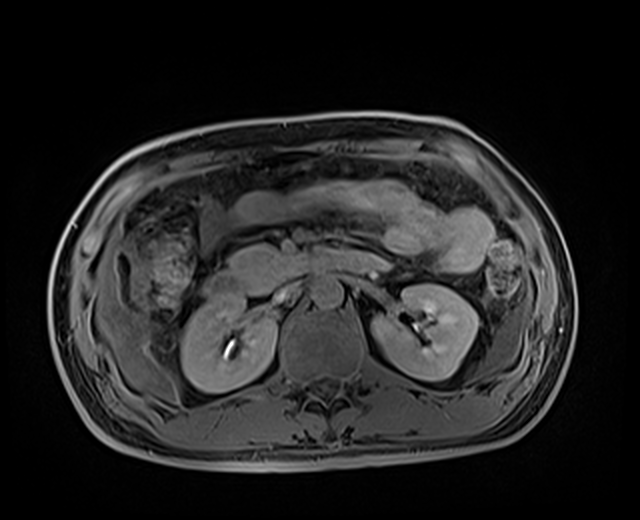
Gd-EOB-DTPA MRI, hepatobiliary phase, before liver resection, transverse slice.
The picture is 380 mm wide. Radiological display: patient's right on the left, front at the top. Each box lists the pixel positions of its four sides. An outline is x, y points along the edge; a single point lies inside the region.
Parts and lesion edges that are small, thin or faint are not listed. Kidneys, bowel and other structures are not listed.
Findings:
- Right paraspinal musculature: outline (258, 400) (287, 402) (284, 418) (319, 418) (321, 443) (304, 429) (305, 437) (293, 443) (251, 449) (188, 449) (162, 433) (168, 422) (180, 416) (200, 410) (241, 408)
- Left paraspinal musculature: outline (386, 390) (397, 390) (430, 404) (485, 396) (495, 402) (499, 417) (483, 429) (443, 439) (388, 439) (383, 435) (352, 437) (349, 427) (343, 431) (336, 429) (336, 418) (340, 414) (369, 414) (372, 406) (368, 400)